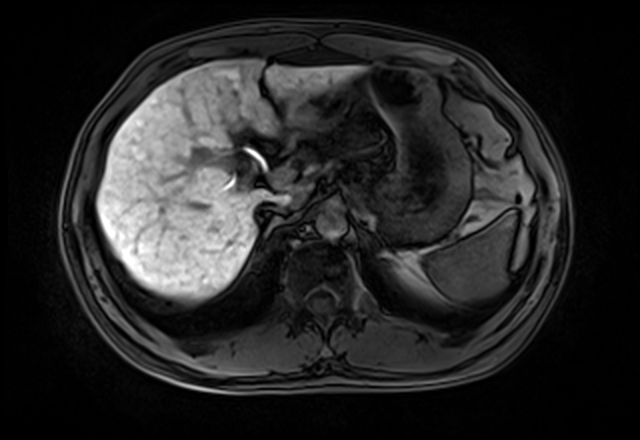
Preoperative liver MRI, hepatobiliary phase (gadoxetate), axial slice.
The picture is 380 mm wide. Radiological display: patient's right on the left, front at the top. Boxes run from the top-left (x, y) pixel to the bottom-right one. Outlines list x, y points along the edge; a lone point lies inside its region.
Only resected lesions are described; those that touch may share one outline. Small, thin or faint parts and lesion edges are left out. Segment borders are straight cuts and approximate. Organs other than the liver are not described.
S3 is seen at (266, 64) to (361, 99). S4: outline 250,58 263,62 257,87 261,99 271,110 271,127 269,131 260,131 244,123 224,131 210,117 184,72 210,62 237,62. S5 is seen at outline 180,74 193,86 205,111 229,142 223,149 196,147 189,165 223,170 236,194 263,192 257,203 194,203 163,191 104,179 110,144 120,126 158,86. S6: outline 104,180 163,192 194,204 253,206 251,219 255,237 243,263 221,289 203,297 168,295 148,287 116,253 102,225 98,194.